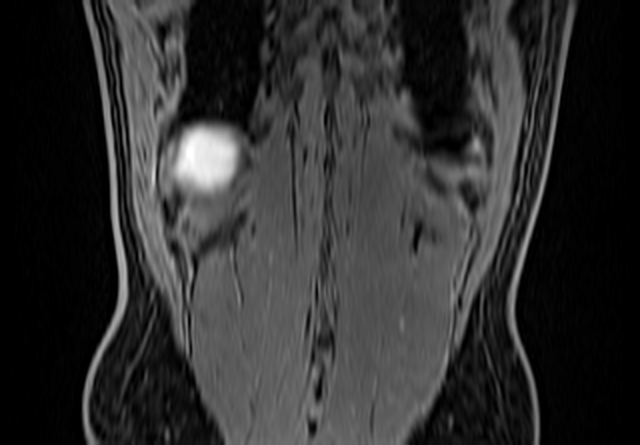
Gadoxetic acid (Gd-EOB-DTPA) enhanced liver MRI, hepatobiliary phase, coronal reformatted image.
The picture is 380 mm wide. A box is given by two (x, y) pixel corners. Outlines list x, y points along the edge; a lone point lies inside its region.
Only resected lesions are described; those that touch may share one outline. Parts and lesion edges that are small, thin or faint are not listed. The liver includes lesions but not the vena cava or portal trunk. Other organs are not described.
The liver lies at (176, 126)-(237, 191).